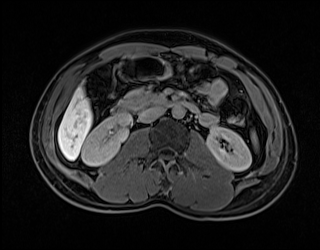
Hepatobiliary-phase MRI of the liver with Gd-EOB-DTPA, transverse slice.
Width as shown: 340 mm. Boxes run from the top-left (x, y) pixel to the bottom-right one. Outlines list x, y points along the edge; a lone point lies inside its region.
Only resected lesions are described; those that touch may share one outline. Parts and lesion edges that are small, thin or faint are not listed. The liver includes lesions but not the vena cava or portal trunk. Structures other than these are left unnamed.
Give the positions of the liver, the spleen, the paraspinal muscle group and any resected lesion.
The liver lies at outline 79,87 82,89 83,96 88,103 90,125 78,154 74,159 69,159 60,147 58,132 71,99. Spleen: outline 251,130 254,130 256,134 256,137 258,142 258,152 256,152 253,147 253,143 251,140 251,136 250,135. The right paraspinal muscle group is seen at outline 128,169 138,169 140,173 145,173 148,170 156,171 159,176 158,191 152,195 149,194 146,199 140,201 107,200 97,192 94,185 100,173 108,176 118,175. The left paraspinal muscle group is seen at outline 191,170 198,172 202,177 227,181 232,186 230,200 215,209 195,209 191,208 189,204 183,205 175,202 172,196 174,181 171,174 177,176 181,173 186,178.
No lesion that was later resected is cut by this slice.